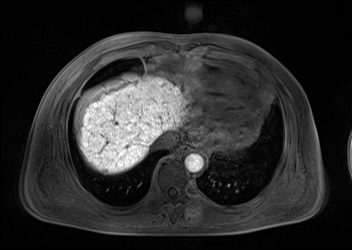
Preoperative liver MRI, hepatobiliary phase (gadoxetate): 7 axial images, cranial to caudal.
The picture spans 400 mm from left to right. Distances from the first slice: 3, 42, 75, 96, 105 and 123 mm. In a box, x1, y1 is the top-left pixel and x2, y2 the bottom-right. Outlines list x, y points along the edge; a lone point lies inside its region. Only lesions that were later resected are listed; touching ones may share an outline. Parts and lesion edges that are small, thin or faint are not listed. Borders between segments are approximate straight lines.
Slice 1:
Seen here: segments II, IV, VII and VIII.
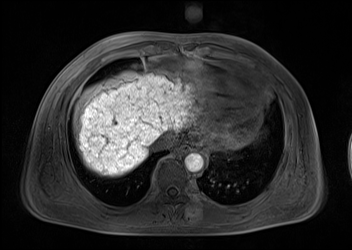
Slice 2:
Seen here: segments II, IV, VII and VIII.
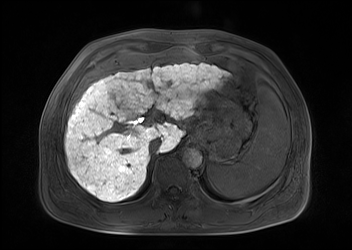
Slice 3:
Seen here: segments I, III, IV, VII and VIII.
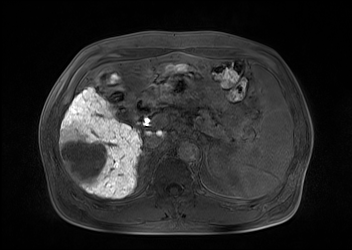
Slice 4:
Seen here: segments III, V and VI. Hepatic lesion at x1=60 y1=139 x2=106 y2=181, lying in segment VI, partly also segment V, measuring 54 mm on this slice, hypointense relative to the liver.
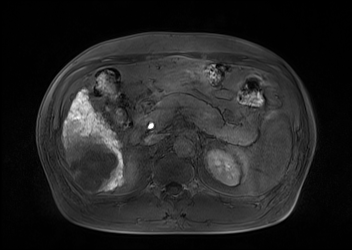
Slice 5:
Seen here: segments V and VI. Hepatic lesion at x1=70 y1=142 x2=118 y2=191, located in segment VI, measuring 59 mm on this slice, hypointense relative to the liver.
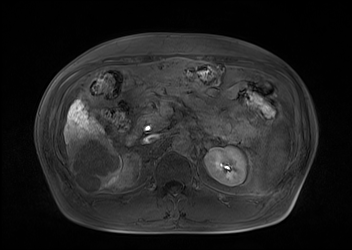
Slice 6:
Seen here: segments V and VI. Hepatic lesion at x1=69 y1=137 x2=120 y2=192, lying in segment VI, longest diameter 64 mm here, hypointense to the surrounding liver.
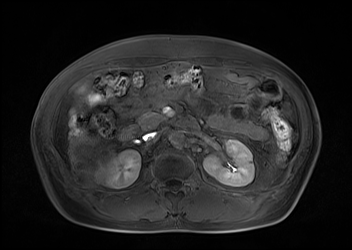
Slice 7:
Seen here: the liver. Hepatic lesion at x1=69 y1=136 x2=110 y2=170, longest diameter 50 mm here, hypointense relative to the liver.
Overall: hepatic lesion in segment VI, up to 64 mm across; later resected. Histology of the resected specimen: hepatocellular carcinoma. Non-tumoral liver on pathology: fibrosis or cirrhosis.